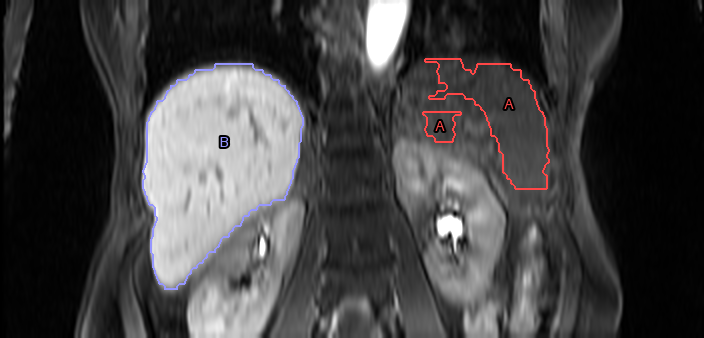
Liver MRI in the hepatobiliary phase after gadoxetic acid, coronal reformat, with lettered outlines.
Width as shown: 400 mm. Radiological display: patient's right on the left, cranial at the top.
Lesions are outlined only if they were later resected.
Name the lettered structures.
A: spleen
B: liver